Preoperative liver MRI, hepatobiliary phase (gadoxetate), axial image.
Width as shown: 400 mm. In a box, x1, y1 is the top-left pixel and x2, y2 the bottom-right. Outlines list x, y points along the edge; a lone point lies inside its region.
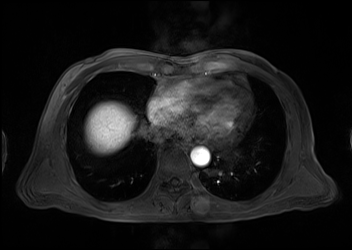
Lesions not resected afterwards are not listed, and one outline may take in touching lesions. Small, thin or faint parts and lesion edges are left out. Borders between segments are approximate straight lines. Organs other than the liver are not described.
{"S4": "outline 110,103 118,104 125,107 126,109 130,112 133,119 132,120 132,119 128,115 121,111 118,108 117,108", "S7": "outline 115,144 123,144 117,149 113,150 110,152 107,152 106,153 102,153 101,152 95,151 90,147 88,146 93,146 94,145 114,145", "S8": "outline 102,102 108,102 131,119 132,128 129,138 125,143 87,145 84,137 85,121 91,109"}
No lesion that was later resected is cut by this slice.